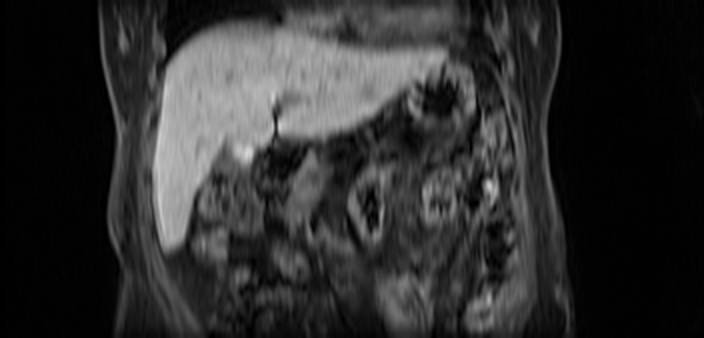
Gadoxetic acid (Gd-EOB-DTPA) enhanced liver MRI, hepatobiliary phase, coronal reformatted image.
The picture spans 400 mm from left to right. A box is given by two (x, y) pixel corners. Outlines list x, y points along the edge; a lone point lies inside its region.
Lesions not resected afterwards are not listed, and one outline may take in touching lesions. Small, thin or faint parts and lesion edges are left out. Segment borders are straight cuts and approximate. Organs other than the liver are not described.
{"segment 2": "outline (309, 47) (333, 48) (335, 53) (362, 53) (365, 58) (420, 58) (423, 63) (434, 63) (435, 67) (421, 68) (382, 105) (299, 105) (296, 96) (302, 83) (304, 48)", "segment 3": "outline (297, 105) (379, 106) (379, 109) (360, 126) (345, 126) (342, 131) (329, 131) (326, 136) (281, 136) (276, 130) (278, 117) (289, 106)", "segment 4": "outline (233, 26) (256, 26) (269, 37) (298, 37) (309, 43) (303, 48) (301, 83) (295, 99) (273, 101) (270, 142) (225, 142) (218, 135) (226, 122) (212, 114) (210, 96) (224, 83) (232, 61)", "segment 5": "outline (157, 132) (217, 132) (223, 138) (219, 157) (213, 159) (207, 178) (202, 179) (193, 191) (183, 246) (175, 247) (173, 252) (166, 252) (162, 246) (156, 225) (152, 149) (158, 141)", "segment 8": "outline (213, 26) (231, 27) (231, 61) (223, 83) (209, 96) (209, 104) (213, 107) (211, 114) (220, 116) (225, 125) (220, 131) (158, 131) (156, 122) (162, 109) (164, 75) (170, 59) (191, 37) (210, 32)"}